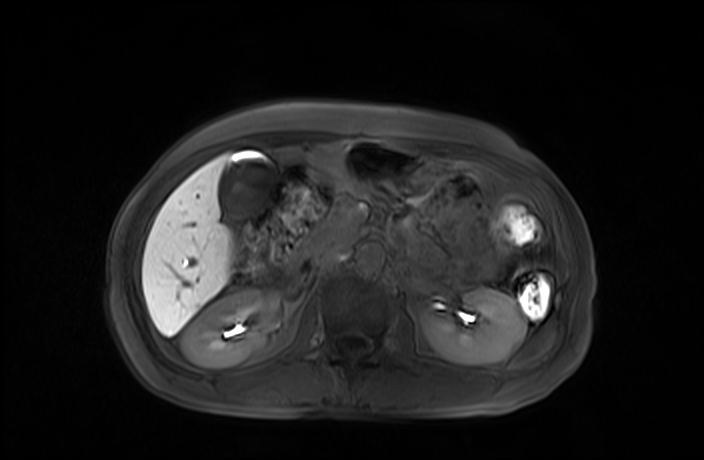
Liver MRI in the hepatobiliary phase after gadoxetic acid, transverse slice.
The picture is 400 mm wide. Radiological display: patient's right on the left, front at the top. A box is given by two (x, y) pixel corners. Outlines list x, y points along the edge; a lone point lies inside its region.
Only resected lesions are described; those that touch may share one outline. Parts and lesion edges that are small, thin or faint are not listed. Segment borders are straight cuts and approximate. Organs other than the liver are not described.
{"segment V": "(142, 164)-(233, 271)", "segment VI": "(142, 268)-(229, 337)", "lesion": "(186, 244)-(199, 257); located in segment V; longest diameter 8 mm here"}